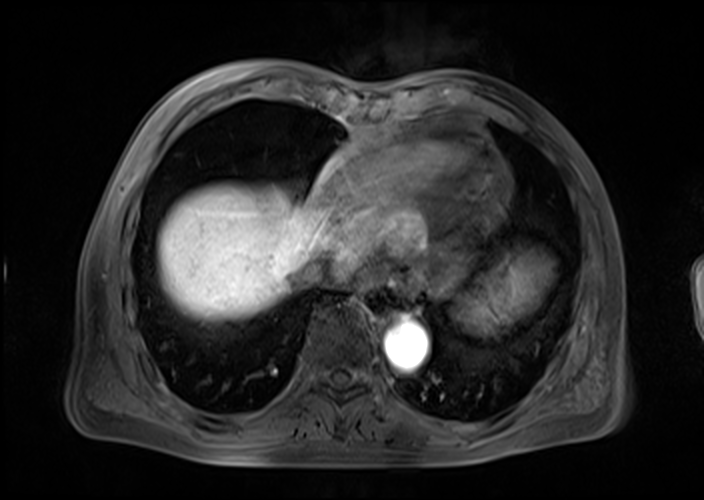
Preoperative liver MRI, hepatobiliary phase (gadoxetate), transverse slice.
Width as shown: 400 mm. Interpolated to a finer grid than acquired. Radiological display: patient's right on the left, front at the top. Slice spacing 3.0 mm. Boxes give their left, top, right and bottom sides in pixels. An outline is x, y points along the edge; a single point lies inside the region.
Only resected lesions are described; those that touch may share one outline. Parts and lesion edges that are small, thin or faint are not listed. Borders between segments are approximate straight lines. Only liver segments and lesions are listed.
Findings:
- Segment 4: outline (218, 182) (281, 186) (287, 194) (289, 205) (297, 210) (297, 215) (303, 220) (303, 243) (297, 261) (204, 187)
- Segment 7: outline (164, 286) (281, 286) (281, 289) (275, 305) (261, 315) (220, 323) (188, 311)
- Segment 8: outline (200, 186) (295, 260) (295, 271) (287, 274) (285, 285) (162, 283) (158, 232) (174, 204)
No lesion that was later resected is cut by this slice.